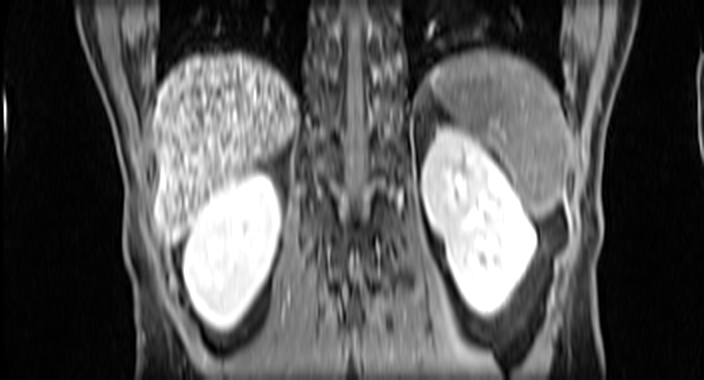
Liver MRI in the hepatobiliary phase after gadoxetic acid, coronal reformatted image.
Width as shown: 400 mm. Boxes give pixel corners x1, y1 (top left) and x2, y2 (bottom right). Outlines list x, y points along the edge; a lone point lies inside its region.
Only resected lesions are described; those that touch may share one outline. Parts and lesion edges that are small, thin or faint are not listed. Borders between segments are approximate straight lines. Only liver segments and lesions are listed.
Segment VI is seen at (190, 163). Segment VII is seen at (214, 92).